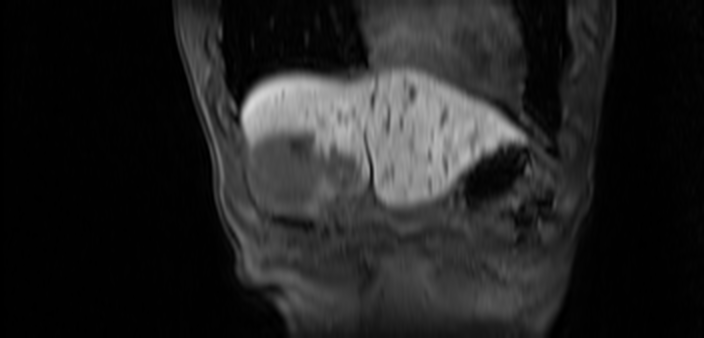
Hepatobiliary-phase MRI of the liver with Gd-EOB-DTPA, coronal reformat.
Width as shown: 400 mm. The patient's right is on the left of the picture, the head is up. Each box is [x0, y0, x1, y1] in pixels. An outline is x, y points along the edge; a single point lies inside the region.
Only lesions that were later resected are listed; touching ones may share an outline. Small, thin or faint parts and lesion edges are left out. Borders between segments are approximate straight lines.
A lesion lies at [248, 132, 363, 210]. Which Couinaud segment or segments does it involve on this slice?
S4.
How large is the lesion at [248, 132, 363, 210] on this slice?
About 66 mm.
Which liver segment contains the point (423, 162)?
S3.
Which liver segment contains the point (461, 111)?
S2.
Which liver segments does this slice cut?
S2, S3, S4, S5 and S8.
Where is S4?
Outline 389,69 434,74 451,85 451,98 407,126 375,157 365,143 369,194 341,194 328,210 279,216 278,207 260,194 260,85 281,74 364,79.